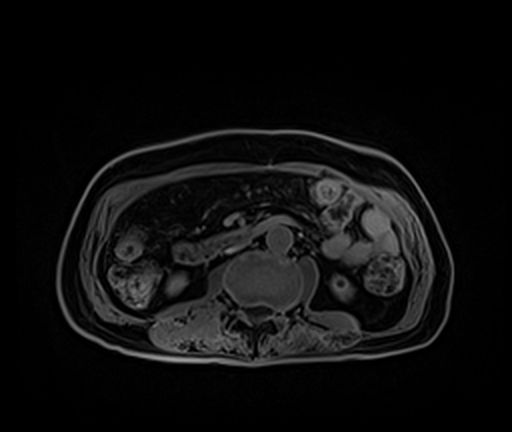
Gadoxetic acid (Gd-EOB-DTPA) enhanced liver MRI, hepatobiliary phase, axial image.
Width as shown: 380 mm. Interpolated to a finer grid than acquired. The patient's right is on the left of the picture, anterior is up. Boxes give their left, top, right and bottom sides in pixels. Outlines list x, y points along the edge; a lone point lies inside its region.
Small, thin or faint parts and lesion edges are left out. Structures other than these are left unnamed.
{"right back muscle group (paraspinal)": "outline (206, 302) (225, 304) (221, 317) (228, 330) (233, 330) (245, 338) (247, 347) (243, 351) (174, 353) (173, 351) (160, 349) (150, 341) (148, 328) (152, 324) (164, 318) (181, 320) (185, 324) (188, 318)", "left back muscle group (paraspinal)": "outline (298, 318) (303, 318) (310, 326) (324, 330) (359, 332) (359, 341) (343, 351) (274, 351) (276, 346) (270, 343) (270, 338) (282, 329) (286, 320) (289, 320) (291, 328)"}